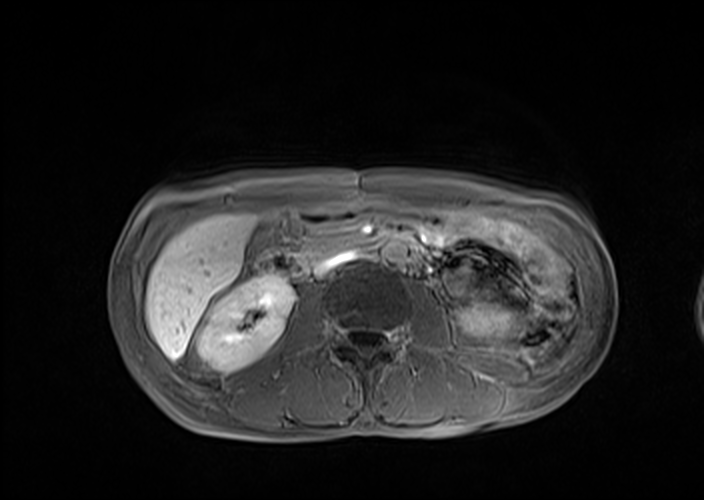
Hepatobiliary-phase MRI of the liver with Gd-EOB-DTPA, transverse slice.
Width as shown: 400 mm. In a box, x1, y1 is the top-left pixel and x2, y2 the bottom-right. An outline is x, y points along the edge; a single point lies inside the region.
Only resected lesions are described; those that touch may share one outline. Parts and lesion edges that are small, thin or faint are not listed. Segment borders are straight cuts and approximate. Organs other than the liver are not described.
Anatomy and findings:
- Segment V (right anterior section, inferior): x1=146 y1=214 x2=257 y2=321
- Segment VI (right posterior section, inferior): outline 198,308 205,309 197,318 191,330 189,343 183,355 175,363 170,363 166,354 162,353 162,348 158,347 158,342 152,337 148,327 148,320 173,316 174,314 181,314